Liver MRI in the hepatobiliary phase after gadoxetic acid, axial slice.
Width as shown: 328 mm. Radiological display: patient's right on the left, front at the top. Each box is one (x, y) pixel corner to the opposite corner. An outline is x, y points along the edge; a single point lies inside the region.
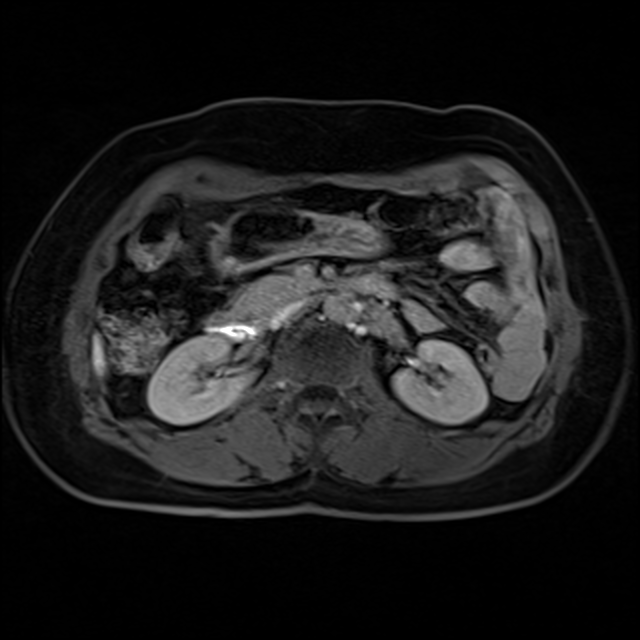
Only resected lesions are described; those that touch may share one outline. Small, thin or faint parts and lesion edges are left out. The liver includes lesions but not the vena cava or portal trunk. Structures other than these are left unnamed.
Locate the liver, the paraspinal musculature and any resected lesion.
The liver occupies (92, 332) to (103, 373). The right paraspinal musculature lies at (158, 410) to (309, 481). The left paraspinal musculature occupies (320, 418) to (495, 485).
No resected lesion lies on this slice.